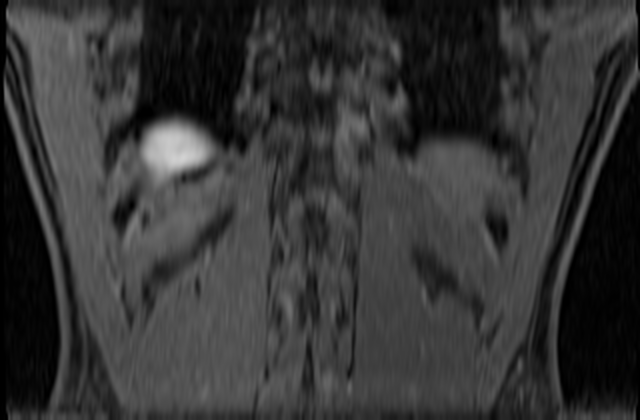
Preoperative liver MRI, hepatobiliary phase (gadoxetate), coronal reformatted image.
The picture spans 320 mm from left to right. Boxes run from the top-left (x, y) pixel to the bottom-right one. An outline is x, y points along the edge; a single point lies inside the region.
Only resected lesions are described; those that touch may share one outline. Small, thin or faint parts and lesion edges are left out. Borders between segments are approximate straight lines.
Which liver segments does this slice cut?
Segment VII.
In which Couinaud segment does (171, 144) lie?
Segment VII.